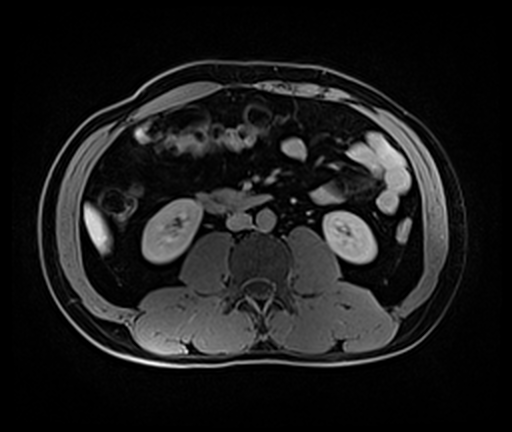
Hepatobiliary-phase MRI of the liver with Gd-EOB-DTPA, transverse slice.
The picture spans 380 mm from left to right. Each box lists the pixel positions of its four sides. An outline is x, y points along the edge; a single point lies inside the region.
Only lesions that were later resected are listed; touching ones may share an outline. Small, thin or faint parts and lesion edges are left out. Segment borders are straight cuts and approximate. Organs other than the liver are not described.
Anatomy and findings:
- Segment VI: outline (94, 220) (101, 220) (103, 229) (105, 230) (105, 235) (107, 236) (107, 245) (103, 251) (98, 249) (98, 246) (92, 241) (90, 232) (88, 231) (88, 226) (86, 225) (86, 222) (93, 222)